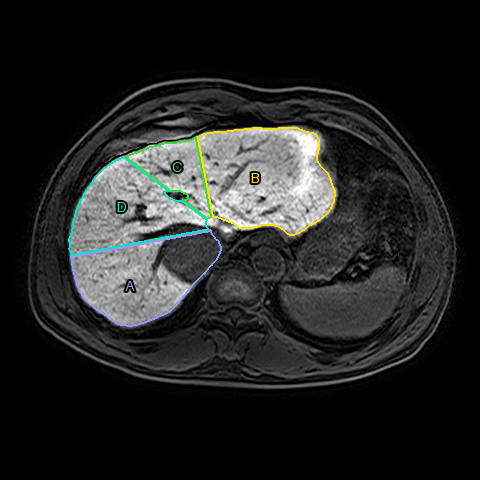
Gd-EOB-DTPA MRI, hepatobiliary phase, before liver resection, axial slice, with lettered outlines.
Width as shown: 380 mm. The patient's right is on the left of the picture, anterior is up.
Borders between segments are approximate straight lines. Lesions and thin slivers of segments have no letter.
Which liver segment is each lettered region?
A: segment VII
B: segment II
C: segment IV
D: segment VIII